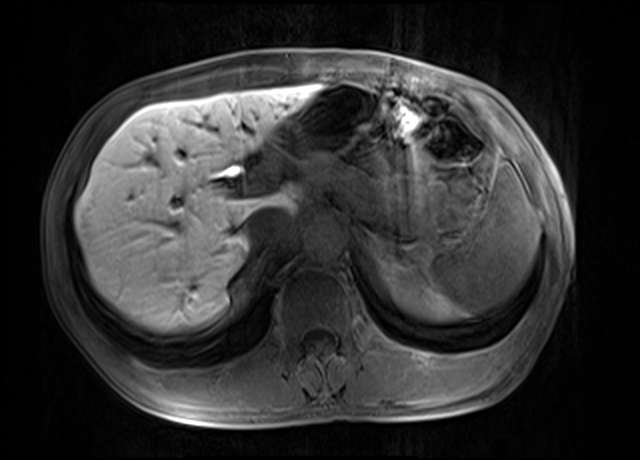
Preoperative liver MRI, hepatobiliary phase (gadoxetate), axial slice.
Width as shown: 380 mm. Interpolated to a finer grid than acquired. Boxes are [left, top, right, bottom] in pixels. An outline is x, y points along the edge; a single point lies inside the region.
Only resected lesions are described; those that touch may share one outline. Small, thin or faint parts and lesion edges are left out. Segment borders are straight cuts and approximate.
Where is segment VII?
Outline 158,226 243,226 249,232 247,253 241,256 241,263 225,284 227,303 211,317 193,325 156,329 132,319 94,285 78,228 107,230.
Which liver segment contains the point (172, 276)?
Segment VII.
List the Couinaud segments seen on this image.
Segments I, III, IV, VII and VIII.
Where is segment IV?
Outline 218,94 239,94 245,119 237,127 249,138 249,147 230,157 217,171 204,173 192,165 188,154 164,133 150,108 168,102 203,100.
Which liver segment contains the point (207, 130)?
Segment IV.
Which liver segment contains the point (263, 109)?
Segment III.